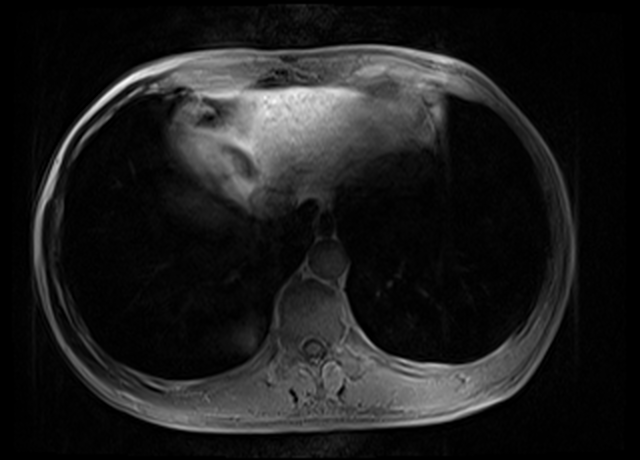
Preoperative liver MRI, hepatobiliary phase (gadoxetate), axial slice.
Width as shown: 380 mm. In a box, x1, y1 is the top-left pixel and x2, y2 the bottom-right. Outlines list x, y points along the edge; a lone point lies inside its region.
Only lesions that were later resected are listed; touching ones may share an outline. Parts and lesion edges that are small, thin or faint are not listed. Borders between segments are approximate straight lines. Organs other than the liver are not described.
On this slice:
- S2: outline 286,88 343,88 353,92 355,97 343,127 329,145 309,157 286,159 266,169 260,155 258,92
- S4: outline 246,92 257,92 261,163 256,165 245,151 235,145 229,148 239,164 241,175 251,182 249,189 240,189 198,157 186,140 194,130 221,130 229,126 238,115 242,94
- S8: outline 186,146 210,168 213,168 224,180 227,180 241,191 239,193 232,193 221,183 214,181 199,169 196,169 186,155
No lesion that was later resected is cut by this slice.